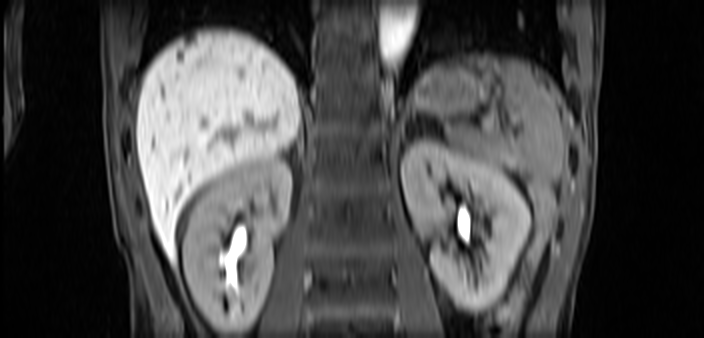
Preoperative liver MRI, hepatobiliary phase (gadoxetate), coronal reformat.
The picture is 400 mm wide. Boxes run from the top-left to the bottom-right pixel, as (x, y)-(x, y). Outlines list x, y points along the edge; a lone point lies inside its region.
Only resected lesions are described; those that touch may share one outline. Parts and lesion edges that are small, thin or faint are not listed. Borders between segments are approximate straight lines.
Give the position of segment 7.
Outline (193, 32) (240, 32) (260, 42) (291, 75) (299, 115) (182, 115) (183, 111) (204, 109) (196, 104) (196, 91) (185, 84) (167, 84) (164, 78) (147, 78) (146, 74) (149, 68) (166, 69) (178, 56) (176, 43).
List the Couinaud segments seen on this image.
Segments 5, 6, 7 and 8.
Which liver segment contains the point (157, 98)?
Segment 8.